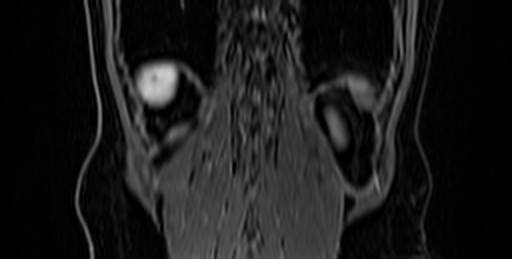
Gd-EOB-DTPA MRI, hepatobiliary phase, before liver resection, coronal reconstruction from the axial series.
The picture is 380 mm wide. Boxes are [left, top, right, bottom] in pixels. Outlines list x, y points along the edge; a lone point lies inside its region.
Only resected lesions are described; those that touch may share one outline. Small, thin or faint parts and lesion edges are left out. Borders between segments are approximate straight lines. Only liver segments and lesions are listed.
{"segment 6": "outline 145,73 172,73 173,83 169,95 162,100 149,100 140,87"}